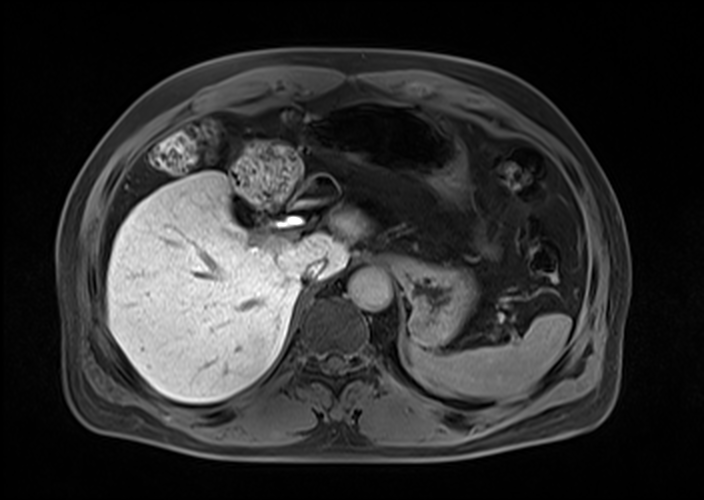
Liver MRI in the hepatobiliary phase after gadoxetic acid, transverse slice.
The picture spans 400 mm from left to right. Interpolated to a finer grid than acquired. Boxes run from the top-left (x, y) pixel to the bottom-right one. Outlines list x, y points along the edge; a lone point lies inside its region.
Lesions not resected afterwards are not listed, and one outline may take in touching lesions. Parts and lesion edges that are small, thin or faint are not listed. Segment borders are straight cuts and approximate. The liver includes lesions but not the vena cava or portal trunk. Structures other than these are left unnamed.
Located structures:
- Liver: (106, 170) to (347, 403)
- Spleen: outline 546,316 567,318 569,329 563,334 559,353 519,389 507,393 458,391 434,383 416,367 422,356 443,360 476,350 505,348 506,344 519,342 530,331 532,322